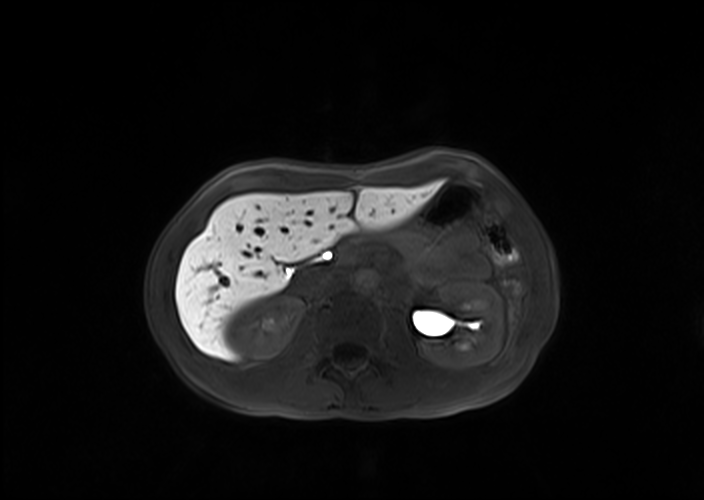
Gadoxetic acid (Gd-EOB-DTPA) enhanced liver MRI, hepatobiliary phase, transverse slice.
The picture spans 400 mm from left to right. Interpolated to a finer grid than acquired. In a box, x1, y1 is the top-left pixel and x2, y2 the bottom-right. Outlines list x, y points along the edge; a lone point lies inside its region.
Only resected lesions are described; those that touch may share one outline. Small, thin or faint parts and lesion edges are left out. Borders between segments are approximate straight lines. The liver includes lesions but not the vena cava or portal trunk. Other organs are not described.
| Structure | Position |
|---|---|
| liver | outline 436,178 445,178 447,183 407,225 368,233 354,217 353,227 347,235 338,237 323,251 297,260 283,289 236,307 225,328 225,339 239,354 237,361 222,361 198,349 188,337 176,309 178,268 186,246 206,229 210,216 222,202 242,194 359,194 364,188 409,188 |
| right back muscle group (paraspinal) | (291, 389) |
| left back muscle group (paraspinal) | outline 394,370 409,370 412,374 479,374 483,385 465,399 441,405 412,405 393,411 366,407 360,397 362,382 368,378 383,380 391,388 |
No lesion that was later resected is cut by this slice.